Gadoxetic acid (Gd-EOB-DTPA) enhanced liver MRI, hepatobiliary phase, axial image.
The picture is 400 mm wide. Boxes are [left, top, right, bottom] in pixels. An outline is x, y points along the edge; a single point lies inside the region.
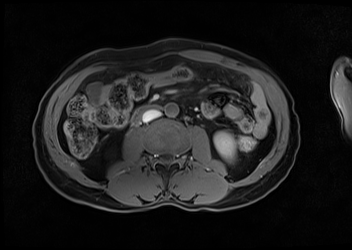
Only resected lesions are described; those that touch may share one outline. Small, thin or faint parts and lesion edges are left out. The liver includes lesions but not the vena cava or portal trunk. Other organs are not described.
Findings:
- Liver: (98, 103)
- Right back muscle group (paraspinal): outline 137,170 141,173 144,170 146,176 153,174 159,178 159,192 155,196 150,200 143,200 138,195 131,195 135,199 136,203 128,203 117,199 109,192 108,186 111,182 122,175
- Left back muscle group (paraspinal): outline 193,168 196,168 204,174 217,178 223,184 223,194 211,202 198,204 195,203 195,200 199,196 197,193 189,200 181,200 175,196 170,191 171,180 178,174 190,174
This slice passes through no resected lesion.